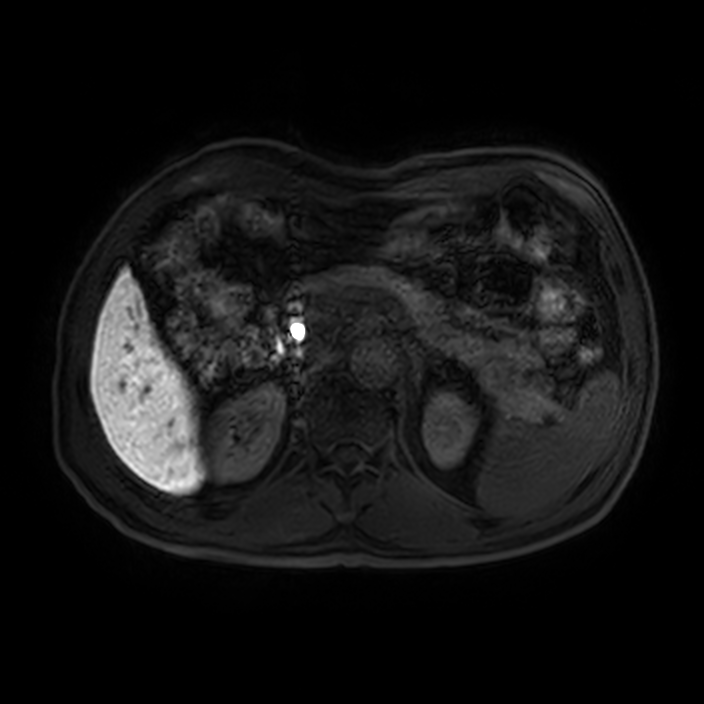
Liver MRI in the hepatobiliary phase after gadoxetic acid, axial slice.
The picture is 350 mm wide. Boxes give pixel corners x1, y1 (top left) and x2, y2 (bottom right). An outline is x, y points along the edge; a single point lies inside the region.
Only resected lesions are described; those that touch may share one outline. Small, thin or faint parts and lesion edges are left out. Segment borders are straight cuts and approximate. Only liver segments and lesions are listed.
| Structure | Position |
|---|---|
| S5 | outline 124,260 147,304 153,333 163,353 181,366 185,385 178,383 175,387 94,401 92,356 108,292 |
| S6 | outline 160,388 177,388 193,420 193,445 201,479 189,491 168,491 140,477 108,441 96,409 96,402 102,400 |